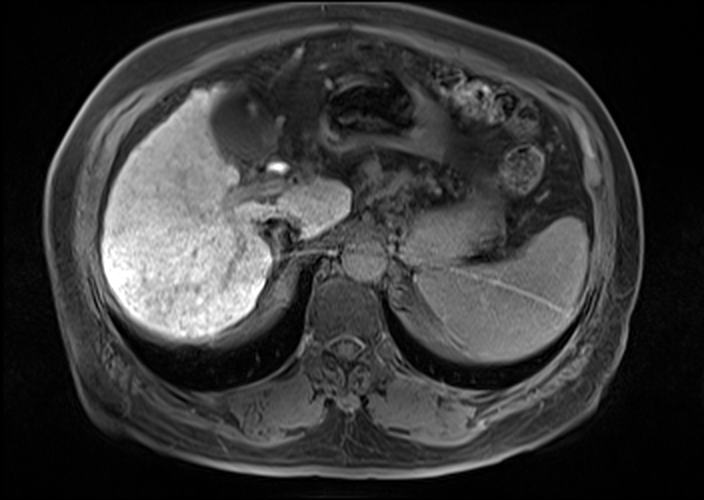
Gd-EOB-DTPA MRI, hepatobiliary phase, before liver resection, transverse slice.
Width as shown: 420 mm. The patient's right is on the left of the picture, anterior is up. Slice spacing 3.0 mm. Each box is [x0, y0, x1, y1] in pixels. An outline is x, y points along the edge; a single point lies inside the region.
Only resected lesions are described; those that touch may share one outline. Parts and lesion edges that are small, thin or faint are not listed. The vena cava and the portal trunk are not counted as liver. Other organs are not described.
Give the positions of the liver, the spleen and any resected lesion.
The liver is seen at outline 210,88 225,88 211,106 207,122 211,141 219,159 239,172 225,201 239,206 253,200 259,206 257,239 267,244 271,267 251,311 205,341 174,341 126,315 126,308 116,299 104,275 100,236 110,188 116,174 128,163 126,156 190,97 190,90 and outline 314,180 339,180 347,186 349,211 317,235 306,237 295,219 280,215 278,200 288,190. The spleen occupies outline 562,218 575,218 583,226 585,267 557,331 535,349 497,359 466,349 426,303 418,278 511,262.
No resected lesion lies on this slice.